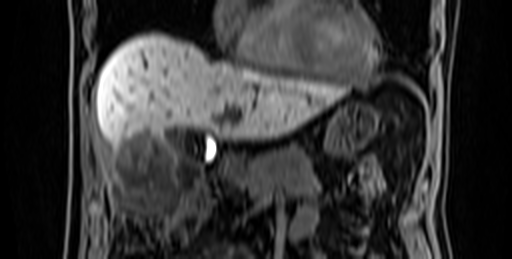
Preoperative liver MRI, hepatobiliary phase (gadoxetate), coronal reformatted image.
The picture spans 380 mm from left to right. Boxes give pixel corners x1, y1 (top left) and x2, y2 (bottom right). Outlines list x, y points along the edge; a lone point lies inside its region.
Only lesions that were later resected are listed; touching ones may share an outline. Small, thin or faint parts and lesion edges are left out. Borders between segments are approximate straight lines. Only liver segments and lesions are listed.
{"segment II": "x1=224 y1=65 x2=349 y2=109", "segment III": "x1=222 y1=109 x2=323 y2=141", "segment IV": "outline 185,40 193,41 191,47 197,53 205,53 209,65 214,61 233,61 235,65 227,104 221,112 207,114 223,122 220,137 216,128 170,128 168,124 168,86 178,79", "segment V": "x1=98 y1=117 x2=203 y2=218", "segment VIII": "outline 133,32 170,32 172,36 185,37 177,65 177,79 167,86 167,116 97,117 98,65 108,49 112,49 119,40 131,36", "liver lesion": "x1=106 y1=130 x2=181 y2=218; in segment V; measuring 75 mm on this slice; darker than the surrounding parenchyma"}